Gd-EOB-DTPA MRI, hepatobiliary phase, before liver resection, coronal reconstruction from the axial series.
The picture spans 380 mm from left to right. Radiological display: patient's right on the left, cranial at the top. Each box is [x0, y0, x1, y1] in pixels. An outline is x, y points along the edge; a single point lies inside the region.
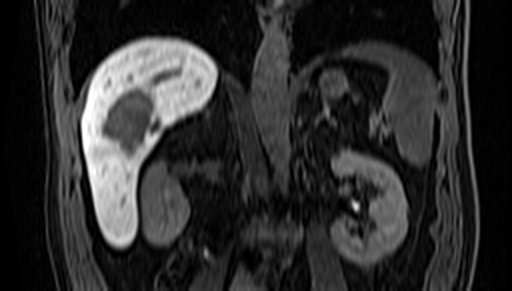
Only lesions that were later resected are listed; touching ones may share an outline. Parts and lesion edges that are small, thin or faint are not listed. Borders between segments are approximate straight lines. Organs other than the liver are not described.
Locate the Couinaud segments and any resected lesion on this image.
Segment VI occupies outline 87,105 201,105 196,112 189,112 169,128 163,128 145,154 135,183 137,225 126,246 113,246 104,237 96,217 82,140 82,118. Segment VII: outline 147,36 186,40 207,53 217,75 211,95 204,104 100,104 112,95 108,77 100,65 118,49 124,49 133,40 145,40. Segment VIII is seen at outline 99,68 107,77 111,95 108,100 101,100 99,104 88,104 90,86 94,79 94,73. The focal liver lesion lies at outline 127,89 144,89 151,94 153,102 153,111 143,144 137,144 134,153 127,153 122,144 114,144 104,132 104,118 110,106, lying in segment VI with extension into segment VII, longest diameter 50 mm here, hypointense relative to the liver.